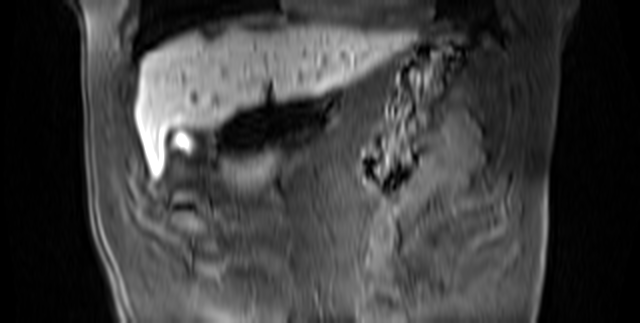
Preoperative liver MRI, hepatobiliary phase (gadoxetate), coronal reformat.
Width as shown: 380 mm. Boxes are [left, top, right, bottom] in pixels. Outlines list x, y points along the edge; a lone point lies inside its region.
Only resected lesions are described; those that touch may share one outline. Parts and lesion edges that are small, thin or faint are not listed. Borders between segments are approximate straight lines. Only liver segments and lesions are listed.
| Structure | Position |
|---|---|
| segment II | [272, 21, 415, 66] |
| segment III | [272, 67, 369, 96] |
| segment IV | [140, 26, 279, 127] |
| segment V | outline 151,112 155,127 151,127 149,131 161,134 165,155 163,162 156,168 150,155 144,152 146,129 140,126 136,116 136,113 |